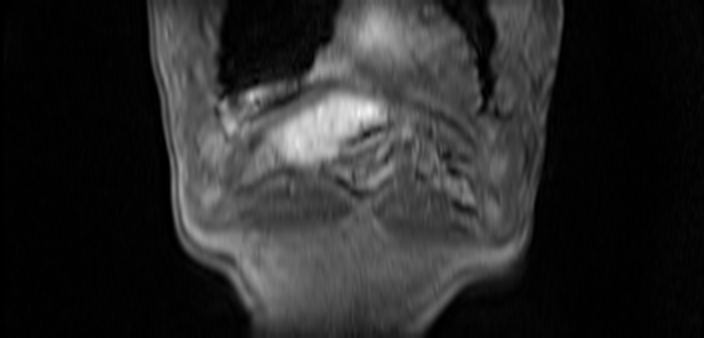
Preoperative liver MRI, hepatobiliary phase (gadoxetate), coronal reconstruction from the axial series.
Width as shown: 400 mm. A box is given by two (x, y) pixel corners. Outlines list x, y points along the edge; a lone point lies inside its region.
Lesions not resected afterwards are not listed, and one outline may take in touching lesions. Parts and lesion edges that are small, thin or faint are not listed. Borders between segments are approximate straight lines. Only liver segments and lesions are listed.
Segment 2 lies at (337, 107). Segment 3 lies at (307, 144).